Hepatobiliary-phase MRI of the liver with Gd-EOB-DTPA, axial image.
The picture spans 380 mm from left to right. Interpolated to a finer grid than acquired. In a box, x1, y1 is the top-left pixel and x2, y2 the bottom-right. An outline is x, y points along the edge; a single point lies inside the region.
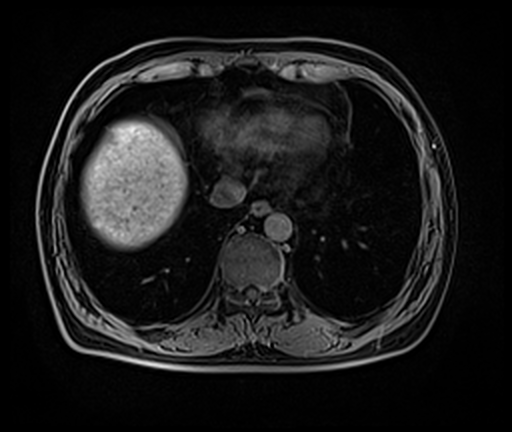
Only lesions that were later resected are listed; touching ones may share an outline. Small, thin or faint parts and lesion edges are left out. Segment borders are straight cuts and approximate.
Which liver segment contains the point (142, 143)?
Couinaud segment IV.
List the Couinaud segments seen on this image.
Couinaud segments IV, VII and VIII.